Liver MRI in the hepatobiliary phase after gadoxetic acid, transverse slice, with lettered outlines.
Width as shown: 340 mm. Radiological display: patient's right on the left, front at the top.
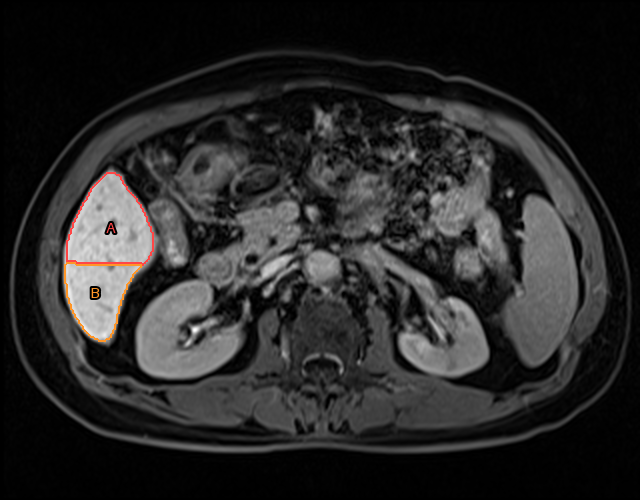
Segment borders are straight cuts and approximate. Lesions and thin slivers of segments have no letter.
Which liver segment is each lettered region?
A: S5
B: S6